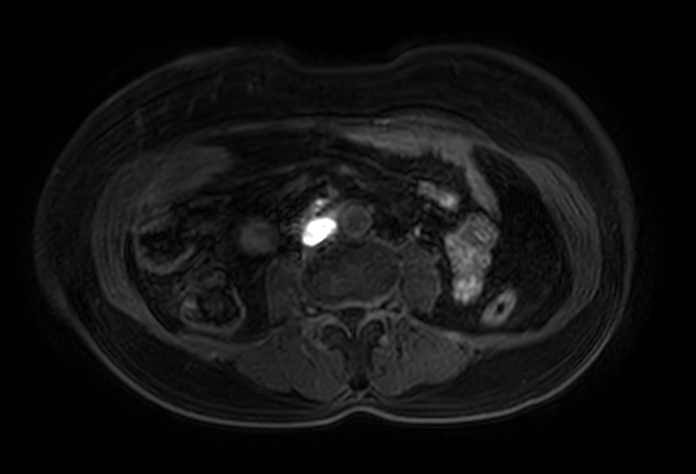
Preoperative liver MRI, hepatobiliary phase (gadoxetate), axial image.
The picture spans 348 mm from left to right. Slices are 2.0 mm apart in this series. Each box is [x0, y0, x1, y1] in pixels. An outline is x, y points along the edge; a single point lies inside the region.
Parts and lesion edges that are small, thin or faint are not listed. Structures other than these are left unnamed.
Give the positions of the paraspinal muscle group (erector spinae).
Right paraspinal muscle group (erector spinae): outline 280,334 301,338 314,354 320,348 337,348 341,352 343,377 335,376 339,387 331,397 308,399 293,385 289,391 276,391 238,371 236,360 242,354. The left paraspinal muscle group (erector spinae) occupies outline 396,320 407,320 457,342 465,354 465,369 445,383 426,381 399,393 380,389 372,379 372,350.